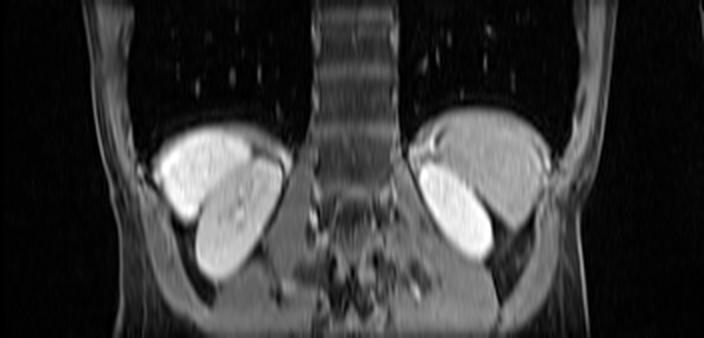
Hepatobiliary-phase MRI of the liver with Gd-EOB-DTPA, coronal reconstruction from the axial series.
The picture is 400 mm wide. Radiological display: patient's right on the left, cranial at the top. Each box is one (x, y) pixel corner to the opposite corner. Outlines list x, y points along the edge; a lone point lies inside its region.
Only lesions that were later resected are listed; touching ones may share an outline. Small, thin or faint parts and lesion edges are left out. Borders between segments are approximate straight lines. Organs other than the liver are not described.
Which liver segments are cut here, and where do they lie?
Segment VI: (160, 142) to (253, 221). Segment VII is seen at (180, 132) to (239, 142).
This slice passes through no resected lesion.